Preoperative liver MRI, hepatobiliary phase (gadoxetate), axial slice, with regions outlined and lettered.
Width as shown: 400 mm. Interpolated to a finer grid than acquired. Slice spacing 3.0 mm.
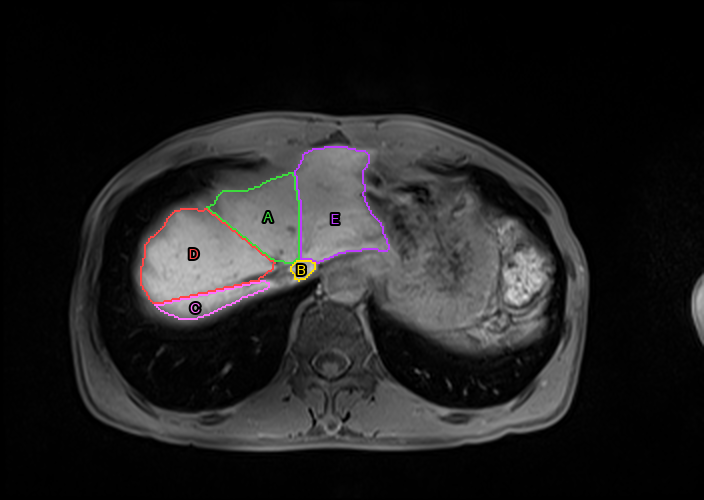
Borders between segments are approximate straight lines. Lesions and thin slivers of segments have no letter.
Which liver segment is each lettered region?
A: S4
B: S1
C: S7
D: S8
E: S2